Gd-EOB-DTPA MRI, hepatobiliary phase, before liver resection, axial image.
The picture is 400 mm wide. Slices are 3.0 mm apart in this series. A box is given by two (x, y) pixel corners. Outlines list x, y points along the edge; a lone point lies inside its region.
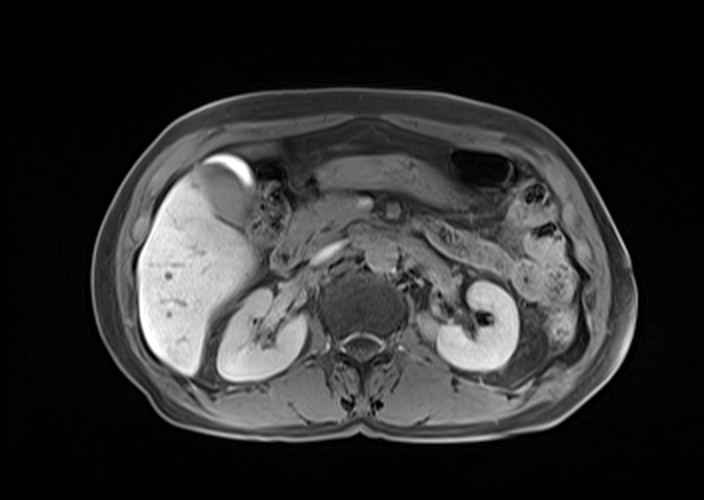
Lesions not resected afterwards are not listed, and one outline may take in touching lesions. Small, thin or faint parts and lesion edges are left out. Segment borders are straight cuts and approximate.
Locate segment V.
Outline (184, 178) (191, 180) (205, 196) (213, 215) (243, 240) (249, 252) (249, 265) (241, 283) (221, 303) (142, 325) (140, 254) (164, 200).
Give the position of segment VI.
Outline (214, 306) (207, 318) (199, 363) (193, 375) (182, 375) (146, 341) (146, 324).
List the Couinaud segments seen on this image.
Segments V and VI.
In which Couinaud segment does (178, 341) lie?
Segment VI.